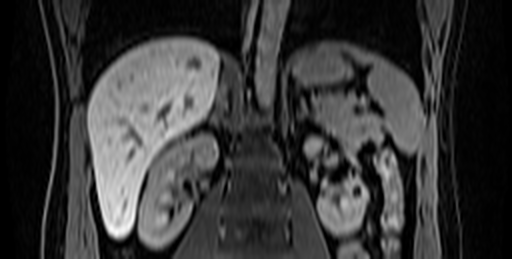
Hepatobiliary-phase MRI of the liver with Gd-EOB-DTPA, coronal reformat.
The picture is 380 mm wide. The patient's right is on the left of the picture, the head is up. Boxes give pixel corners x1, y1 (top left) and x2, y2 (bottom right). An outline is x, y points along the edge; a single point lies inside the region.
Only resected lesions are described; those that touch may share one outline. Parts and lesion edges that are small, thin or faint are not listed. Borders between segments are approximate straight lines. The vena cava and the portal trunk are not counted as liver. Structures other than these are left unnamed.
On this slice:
- Liver: x1=88 y1=36 x2=217 y2=238
- Spleen: outline 321,40 350,40 369,53 379,53 413,82 419,102 415,108 421,136 410,157 396,148 386,110 370,91 368,74 374,65 361,64 349,52 321,56 318,51
No resected lesion lies on this slice.